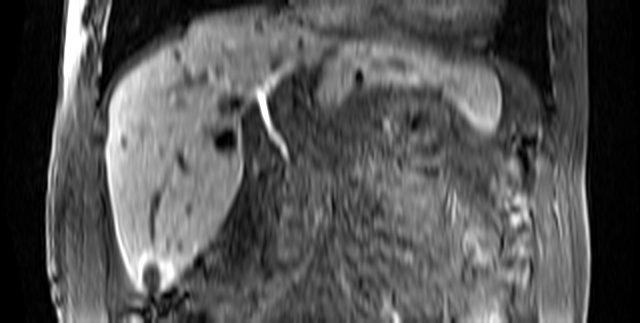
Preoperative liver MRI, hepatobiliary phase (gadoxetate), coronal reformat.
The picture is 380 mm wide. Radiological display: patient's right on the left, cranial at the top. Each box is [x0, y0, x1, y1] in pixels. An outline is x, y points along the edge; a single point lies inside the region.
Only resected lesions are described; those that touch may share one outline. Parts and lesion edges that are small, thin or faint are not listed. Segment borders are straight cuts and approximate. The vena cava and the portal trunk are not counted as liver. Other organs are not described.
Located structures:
- Liver: outline 215,10 260,10 324,40 390,40 461,66 487,66 499,77 497,119 477,125 444,85 355,80 340,100 319,100 326,71 315,60 298,70 270,70 252,90 217,102 221,111 241,112 241,175 223,220 168,287 143,292 116,235 106,160 110,102 128,71
No lesion that was later resected is cut by this slice.